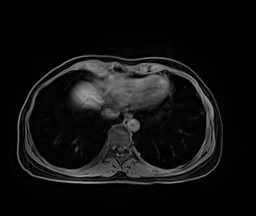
Gadoxetic acid (Gd-EOB-DTPA) enhanced liver MRI, hepatobiliary phase: 8 axial images, cranial to caudal.
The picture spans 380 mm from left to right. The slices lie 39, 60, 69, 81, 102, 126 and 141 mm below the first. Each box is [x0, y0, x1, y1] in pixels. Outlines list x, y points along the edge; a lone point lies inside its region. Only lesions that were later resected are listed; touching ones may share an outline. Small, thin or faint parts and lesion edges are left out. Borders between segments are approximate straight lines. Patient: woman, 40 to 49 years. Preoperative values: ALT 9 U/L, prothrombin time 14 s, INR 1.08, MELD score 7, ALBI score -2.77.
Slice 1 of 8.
Shows segments IV and VIII.
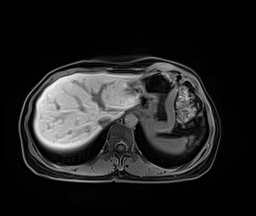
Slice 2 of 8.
Shows segments I, III, IV, VII and VIII.
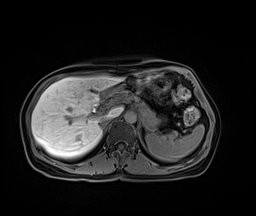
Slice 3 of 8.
Shows segments I, III, IV, VII and VIII.
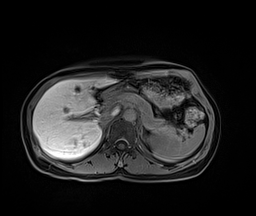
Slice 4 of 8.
Shows segments III, IV, V and VI. Focal liver lesion at [74, 85, 80, 92], in segment IV, longest diameter 13 mm here, hypointense to the surrounding liver.
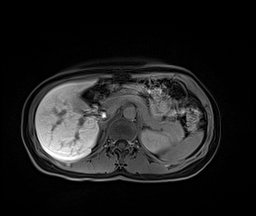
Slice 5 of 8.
Shows segments IV, V and VI.
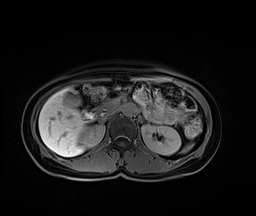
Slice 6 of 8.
Shows segments V and VI.
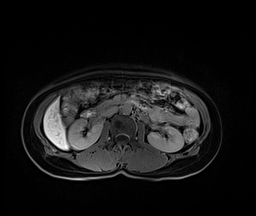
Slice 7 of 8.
Shows the liver.
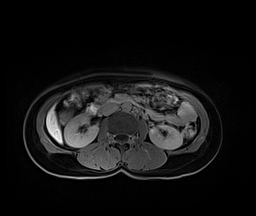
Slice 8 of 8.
Shows the liver.
Summary: focal liver lesion in segment IV, up to 13 mm across; later resected. Pathology after resection: hepatic angiomyolipoma.
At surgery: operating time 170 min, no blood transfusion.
Outcome: no grade B/C post-hepatectomy liver failure.